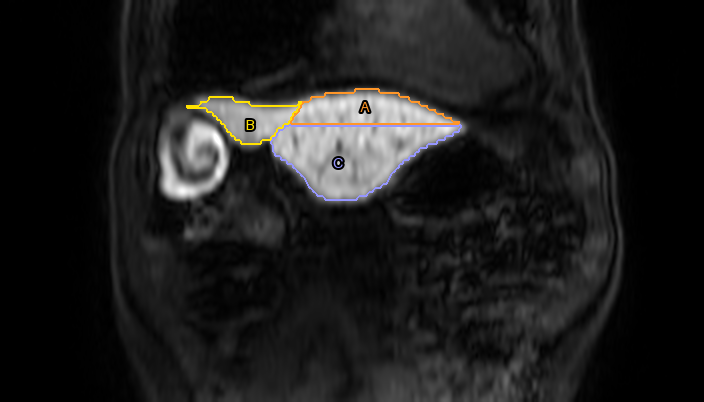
Hepatobiliary-phase MRI of the liver with Gd-EOB-DTPA, coronal reconstruction from the axial series, with regions outlined and lettered.
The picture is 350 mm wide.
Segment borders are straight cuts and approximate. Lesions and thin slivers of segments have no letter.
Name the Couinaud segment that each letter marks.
A: segment II
B: segment IV
C: segment III